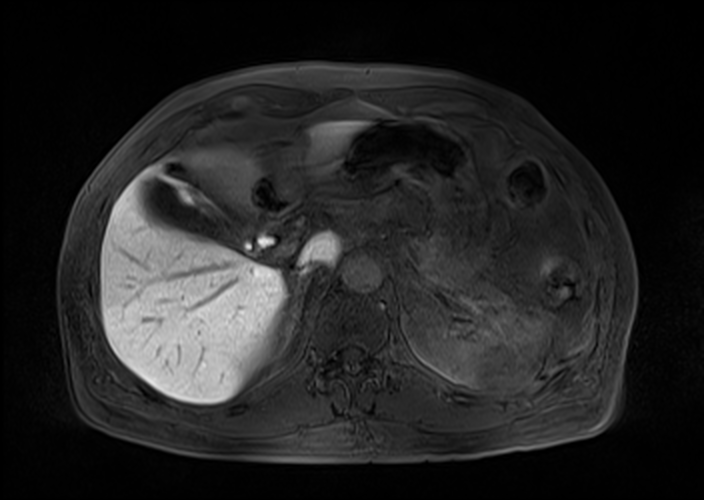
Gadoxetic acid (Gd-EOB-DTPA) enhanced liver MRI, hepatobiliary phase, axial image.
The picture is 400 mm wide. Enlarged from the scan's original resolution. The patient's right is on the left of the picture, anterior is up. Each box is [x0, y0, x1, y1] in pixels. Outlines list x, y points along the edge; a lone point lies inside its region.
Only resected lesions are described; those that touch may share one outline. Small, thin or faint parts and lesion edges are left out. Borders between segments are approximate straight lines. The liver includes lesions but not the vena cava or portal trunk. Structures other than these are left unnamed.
Liver: [102, 182, 283, 403] and [296, 230, 341, 267] and [312, 122, 357, 147]. The spleen occupies [482, 346, 529, 391].
No lesion that was later resected is cut by this slice.